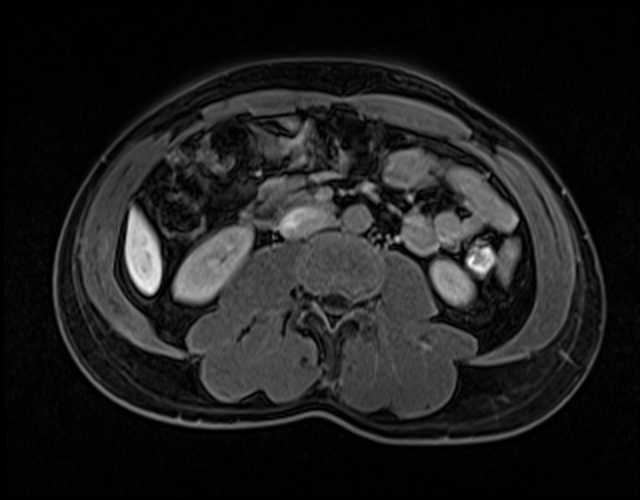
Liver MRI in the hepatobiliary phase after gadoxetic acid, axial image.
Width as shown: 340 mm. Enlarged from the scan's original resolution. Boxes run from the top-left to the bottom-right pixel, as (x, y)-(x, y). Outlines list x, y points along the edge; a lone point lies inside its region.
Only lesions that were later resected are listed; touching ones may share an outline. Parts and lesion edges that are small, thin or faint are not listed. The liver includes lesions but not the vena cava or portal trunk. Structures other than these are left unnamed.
Liver: (126, 212)-(161, 293).